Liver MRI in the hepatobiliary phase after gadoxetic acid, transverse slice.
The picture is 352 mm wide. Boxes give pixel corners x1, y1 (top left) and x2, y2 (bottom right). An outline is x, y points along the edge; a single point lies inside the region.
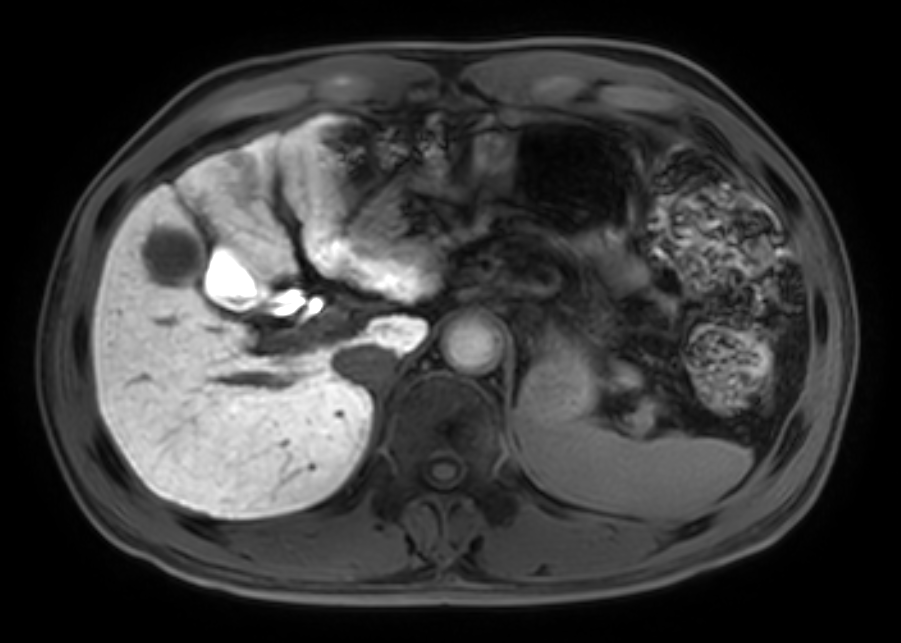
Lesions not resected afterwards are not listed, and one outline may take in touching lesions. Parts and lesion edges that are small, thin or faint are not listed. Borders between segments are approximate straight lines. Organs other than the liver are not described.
Couinaud segment I lies at x1=356 y1=313 x2=427 y2=353. Couinaud segment III: outline 311,123 318,125 327,162 335,201 335,236 360,258 392,261 412,268 422,285 414,298 403,300 372,287 352,267 324,271 309,255 303,222 287,193 284,169 277,165 275,139. Couinaud segment IV occupies x1=113 y1=139 x2=292 y2=275. Couinaud segment V lies at outline 113,243 200,276 194,290 219,316 242,328 251,356 285,368 324,350 330,354 331,371 262,374 240,383 244,384 101,408 93,323. Couinaud segment VI is seen at x1=101 y1=372 x2=371 y2=517.